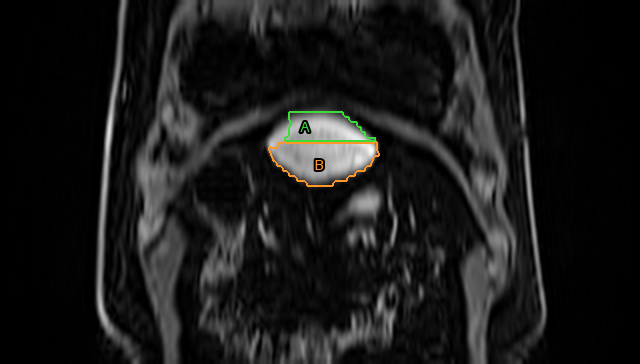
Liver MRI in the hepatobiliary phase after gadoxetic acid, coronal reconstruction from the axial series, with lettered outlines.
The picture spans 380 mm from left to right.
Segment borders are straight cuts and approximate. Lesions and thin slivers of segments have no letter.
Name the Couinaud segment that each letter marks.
A: S2
B: S3